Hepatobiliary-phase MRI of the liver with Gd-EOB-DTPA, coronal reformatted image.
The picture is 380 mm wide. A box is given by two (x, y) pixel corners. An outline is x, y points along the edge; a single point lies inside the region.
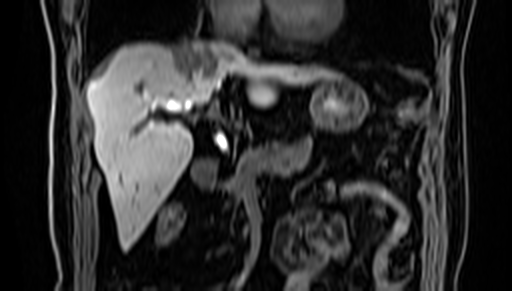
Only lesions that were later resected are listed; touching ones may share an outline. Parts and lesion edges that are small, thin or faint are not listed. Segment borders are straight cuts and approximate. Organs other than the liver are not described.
Couinaud segment II lies at (241, 67). Couinaud segment III is seen at (260, 94). Couinaud segment IV lies at (217, 65). Couinaud segment V: (142, 157). Couinaud segment VIII lies at (143, 72). Hepatic lesion: (166, 44)-(219, 80), located in Couinaud segment VIII, partly also Couinaud segment IV, longest diameter 45 mm here, darker than the surrounding parenchyma.